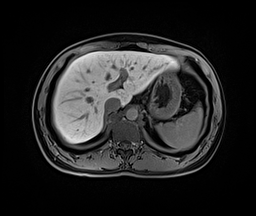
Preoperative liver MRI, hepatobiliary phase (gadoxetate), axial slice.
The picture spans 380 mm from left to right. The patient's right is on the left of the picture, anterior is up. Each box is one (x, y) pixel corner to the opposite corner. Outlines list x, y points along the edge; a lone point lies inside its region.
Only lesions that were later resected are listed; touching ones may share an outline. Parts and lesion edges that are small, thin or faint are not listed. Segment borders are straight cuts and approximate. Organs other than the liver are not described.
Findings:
- Segment I: (124, 96)
- Segment III: (142, 67)
- Segment IV: (111, 63)
- Segment VII: (78, 120)
- Segment VIII: (83, 79)
No resected lesion lies on this slice.